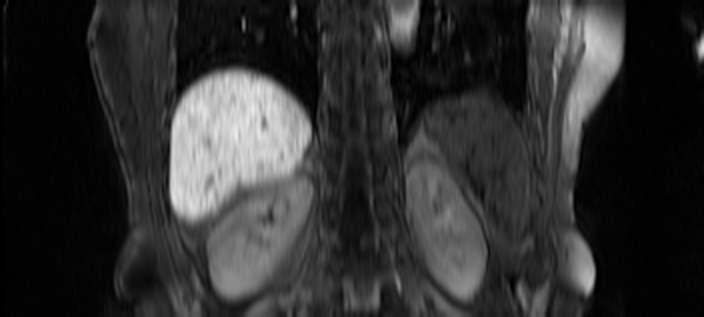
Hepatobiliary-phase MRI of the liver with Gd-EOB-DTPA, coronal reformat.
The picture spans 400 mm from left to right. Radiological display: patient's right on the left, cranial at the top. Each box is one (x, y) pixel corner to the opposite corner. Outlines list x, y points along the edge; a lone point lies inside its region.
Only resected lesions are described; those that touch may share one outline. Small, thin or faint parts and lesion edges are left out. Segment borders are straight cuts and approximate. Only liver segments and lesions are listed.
Segment VI lies at outline 173,126 309,127 309,135 288,179 261,179 258,184 239,184 216,210 207,210 204,216 190,216 188,220 187,216 178,215 170,194. Segment VII lies at outline 231,69 260,74 263,79 270,79 273,85 279,85 301,107 309,126 175,126 174,117 180,101 192,85 198,85 209,74 228,74.